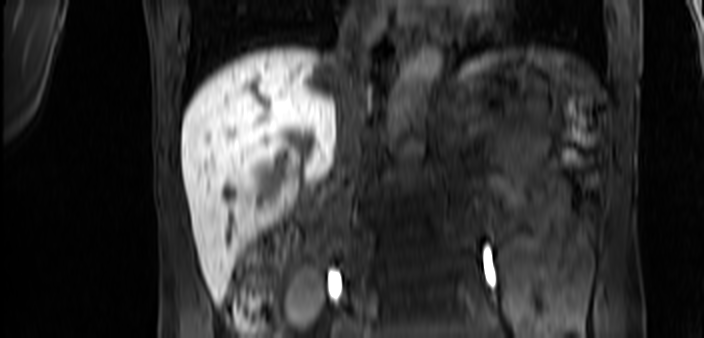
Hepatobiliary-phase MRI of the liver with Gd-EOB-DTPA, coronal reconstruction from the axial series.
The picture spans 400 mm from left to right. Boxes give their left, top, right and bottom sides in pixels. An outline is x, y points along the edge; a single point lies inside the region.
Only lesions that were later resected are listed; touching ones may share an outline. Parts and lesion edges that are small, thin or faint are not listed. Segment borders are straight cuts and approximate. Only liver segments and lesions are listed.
{"segment 5": "outline (183, 126) (335, 127) (331, 162) (321, 178) (304, 179) (306, 189) (291, 191) (309, 199) (293, 202) (293, 215) (285, 217) (288, 226) (269, 226) (243, 244) (220, 300) (210, 289) (188, 215)", "segment 8": "outline (260, 48) (307, 48) (309, 53) (317, 54) (319, 67) (313, 83) (333, 101) (335, 126) (184, 125) (188, 107) (206, 80) (218, 74) (227, 63) (234, 63) (247, 53) (258, 53)", "hepatic lesion": "outline (255, 164) (289, 165) (289, 167) (285, 170) (285, 178) (283, 180) (285, 188) (283, 194) (277, 194) (274, 200) (256, 199) (256, 191) (260, 180) (257, 179) (256, 175) (252, 172); lying in segment 5; longest diameter 27 mm here; darker than the surrounding parenchyma"}